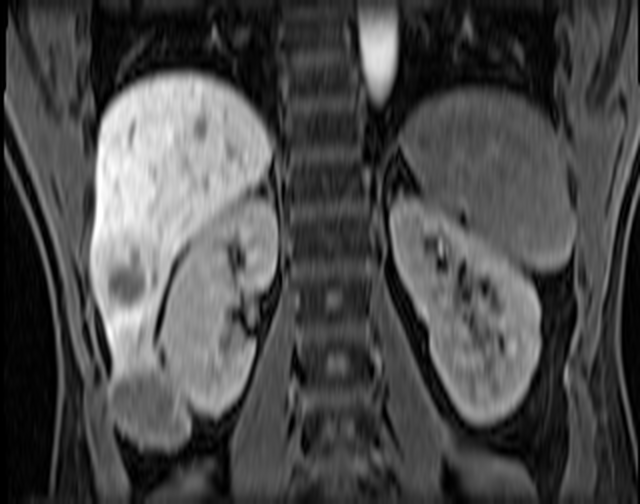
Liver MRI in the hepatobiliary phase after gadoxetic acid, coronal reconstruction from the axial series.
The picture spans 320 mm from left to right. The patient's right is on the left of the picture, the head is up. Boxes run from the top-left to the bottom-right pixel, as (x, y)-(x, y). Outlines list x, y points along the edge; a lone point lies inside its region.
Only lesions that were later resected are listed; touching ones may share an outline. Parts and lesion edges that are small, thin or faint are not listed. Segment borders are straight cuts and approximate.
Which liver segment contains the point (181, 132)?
Segment VII.
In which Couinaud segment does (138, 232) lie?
Segment VI.
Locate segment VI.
Outline (96, 189) (241, 189) (234, 202) (225, 202) (183, 239) (167, 267) (151, 323) (159, 369) (167, 378) (179, 379) (189, 414) (182, 447) (137, 447) (134, 440) (122, 439) (122, 428) (110, 411) (108, 386) (114, 365) (90, 264).
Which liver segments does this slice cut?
Segments VI and VII.
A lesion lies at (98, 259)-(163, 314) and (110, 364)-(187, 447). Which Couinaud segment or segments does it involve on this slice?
Segment VI.